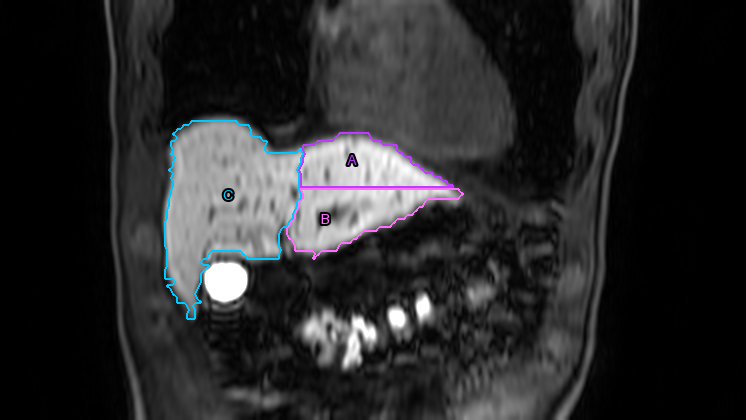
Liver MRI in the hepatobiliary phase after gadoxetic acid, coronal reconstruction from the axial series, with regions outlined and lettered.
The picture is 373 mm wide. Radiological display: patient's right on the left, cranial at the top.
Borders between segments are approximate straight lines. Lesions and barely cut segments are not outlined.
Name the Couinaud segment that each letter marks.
A: segment II (left lateral section, superior)
B: segment III (left lateral section, inferior)
C: segment IV (left medial section)